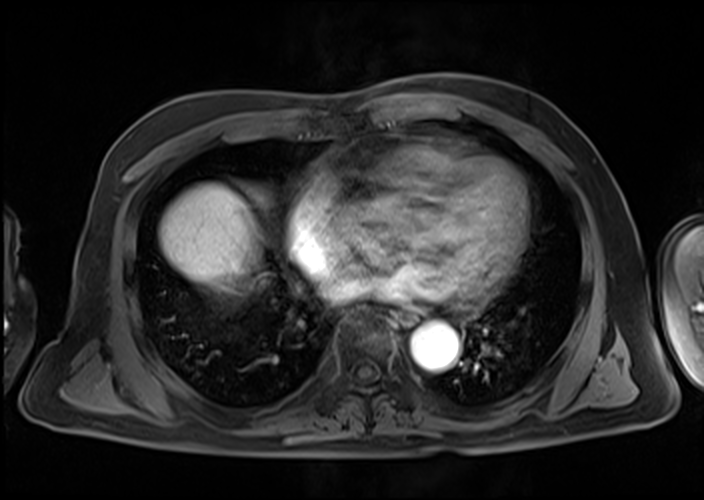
Gadoxetic acid (Gd-EOB-DTPA) enhanced liver MRI, hepatobiliary phase, transverse slice.
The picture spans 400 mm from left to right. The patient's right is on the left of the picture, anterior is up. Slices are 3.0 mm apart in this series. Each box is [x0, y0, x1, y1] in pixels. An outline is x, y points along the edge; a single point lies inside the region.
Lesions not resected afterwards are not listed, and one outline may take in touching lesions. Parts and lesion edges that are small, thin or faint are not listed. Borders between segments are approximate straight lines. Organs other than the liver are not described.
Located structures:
- Couinaud segment IV: outline 204,182 221,184 245,202 253,220 253,241 249,249 162,239 162,220 172,204
- Couinaud segment VIII: outline 162,240 230,250 251,250 251,259 243,266 241,273 231,277 194,281 182,273 164,253
No lesion that was later resected is cut by this slice.